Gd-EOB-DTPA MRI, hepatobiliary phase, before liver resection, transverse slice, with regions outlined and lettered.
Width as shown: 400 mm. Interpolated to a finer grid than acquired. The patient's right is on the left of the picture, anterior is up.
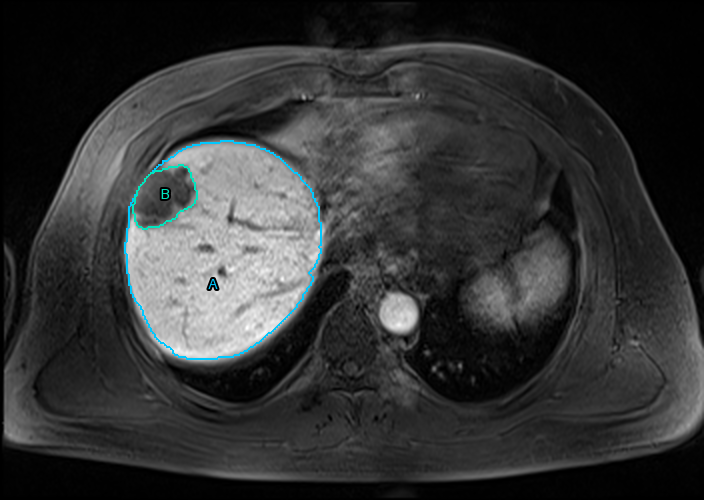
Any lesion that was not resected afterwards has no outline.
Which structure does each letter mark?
A: liver
B: liver lesion (later resected)